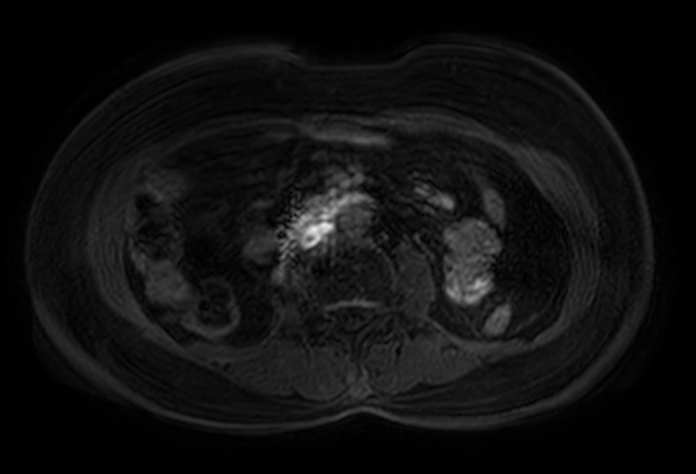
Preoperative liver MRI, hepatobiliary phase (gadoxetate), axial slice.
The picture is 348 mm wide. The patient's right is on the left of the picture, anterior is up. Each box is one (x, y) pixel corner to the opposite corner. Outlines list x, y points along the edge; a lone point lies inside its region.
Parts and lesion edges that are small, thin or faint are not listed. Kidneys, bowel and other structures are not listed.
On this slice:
- Right paraspinal muscle group (erector spinae): outline 280,340 297,340 306,346 333,346 334,356 341,352 341,391 331,399 306,399 295,385 291,386 291,393 258,391 234,379 228,371 253,362
- Left paraspinal muscle group (erector spinae): outline 416,332 441,332 465,352 469,365 459,377 443,383 414,383 405,391 382,389 366,367 368,350 374,344 391,342 404,334 415,340